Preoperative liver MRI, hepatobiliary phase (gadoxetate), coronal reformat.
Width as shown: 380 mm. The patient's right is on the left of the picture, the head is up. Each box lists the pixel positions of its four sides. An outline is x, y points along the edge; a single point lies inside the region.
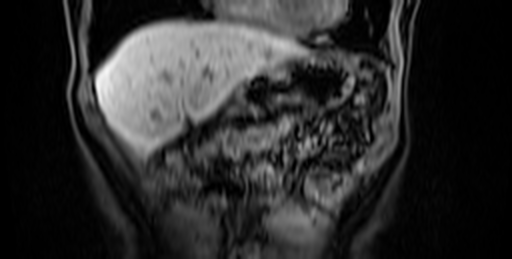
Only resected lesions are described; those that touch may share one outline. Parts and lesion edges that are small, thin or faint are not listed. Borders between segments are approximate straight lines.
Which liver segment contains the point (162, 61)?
Couinaud segment IV.
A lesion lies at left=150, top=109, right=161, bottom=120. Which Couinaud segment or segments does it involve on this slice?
Couinaud segment IV.
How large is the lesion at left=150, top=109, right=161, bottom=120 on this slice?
About 11 mm.
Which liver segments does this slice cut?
Couinaud segments II, III, IV, V and VIII.